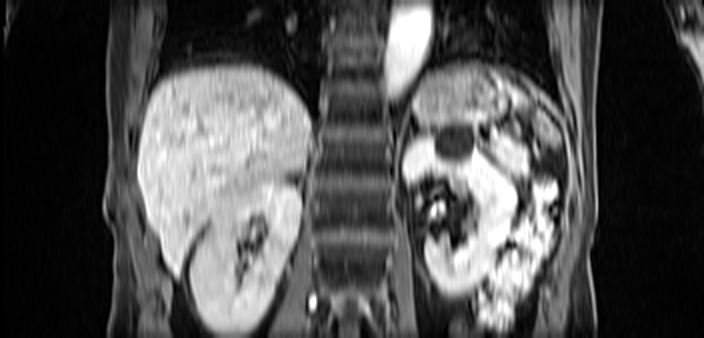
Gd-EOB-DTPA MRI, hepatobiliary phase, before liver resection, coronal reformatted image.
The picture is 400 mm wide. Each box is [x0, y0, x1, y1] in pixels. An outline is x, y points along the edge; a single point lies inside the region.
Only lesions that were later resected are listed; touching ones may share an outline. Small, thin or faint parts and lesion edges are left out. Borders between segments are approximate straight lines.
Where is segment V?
Outline 140,153 159,153 159,231 155,231 148,220 138,178.
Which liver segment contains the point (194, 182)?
Segment VI.
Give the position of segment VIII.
Outline 165,79 167,80 167,109 159,112 159,152 140,152 144,122 148,114 150,101 158,85 162,85.
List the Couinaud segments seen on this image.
Segments V, VI, VII and VIII.
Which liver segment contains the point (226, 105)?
Segment VII.